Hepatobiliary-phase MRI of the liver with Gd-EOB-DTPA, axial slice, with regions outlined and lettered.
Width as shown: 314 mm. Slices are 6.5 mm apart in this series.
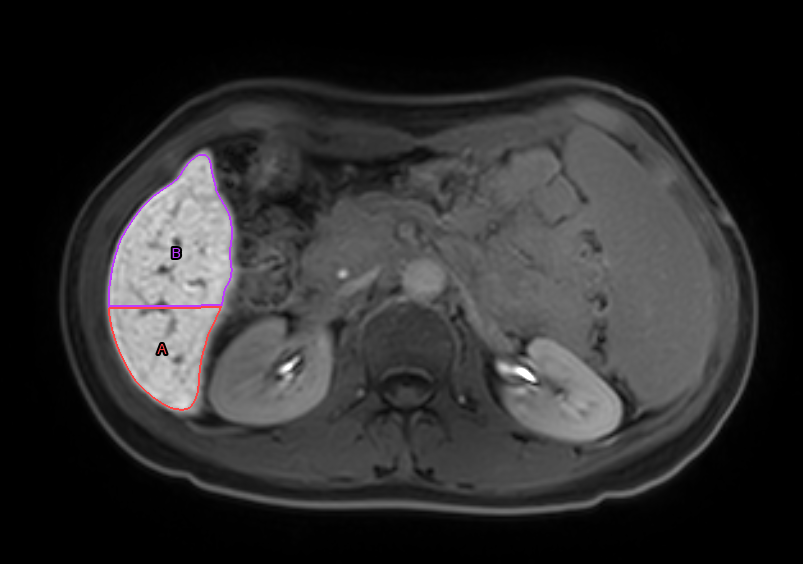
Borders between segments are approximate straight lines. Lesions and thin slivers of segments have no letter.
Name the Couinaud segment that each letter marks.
A: S6
B: S5